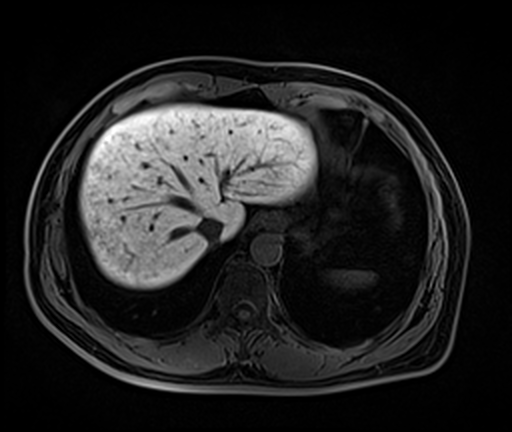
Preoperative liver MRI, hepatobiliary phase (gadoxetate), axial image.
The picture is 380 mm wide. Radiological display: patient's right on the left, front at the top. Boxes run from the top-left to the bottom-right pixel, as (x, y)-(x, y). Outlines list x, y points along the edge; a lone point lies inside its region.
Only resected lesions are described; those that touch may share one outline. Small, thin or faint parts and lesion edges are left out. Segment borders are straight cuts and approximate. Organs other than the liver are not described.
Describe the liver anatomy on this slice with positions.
Segment I lies at (230, 214). Segment II: (260, 157). Segment IV lies at (162, 148). Segment VII lies at (153, 263). Segment VIII lies at (118, 209).